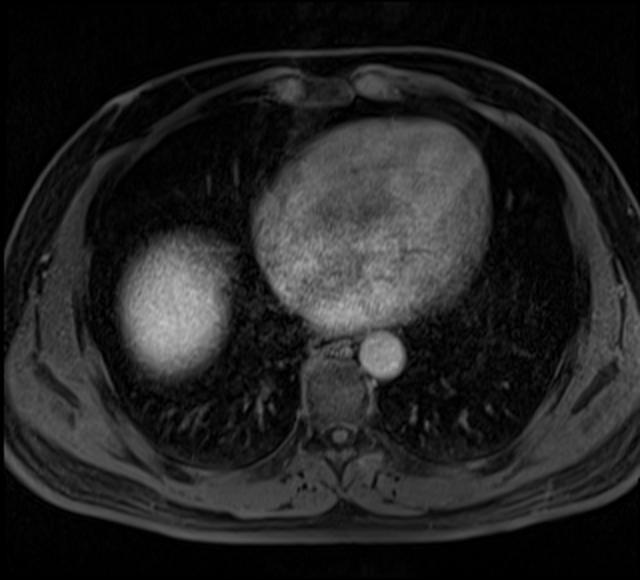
Gadoxetic acid (Gd-EOB-DTPA) enhanced liver MRI, hepatobiliary phase, transverse slice.
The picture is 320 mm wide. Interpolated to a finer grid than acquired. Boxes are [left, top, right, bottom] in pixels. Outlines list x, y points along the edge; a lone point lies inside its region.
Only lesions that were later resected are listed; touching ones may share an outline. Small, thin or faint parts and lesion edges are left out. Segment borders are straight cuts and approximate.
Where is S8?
Outline 166,248 183,252 213,276 219,321 213,337 201,349 150,361 128,327 126,298 138,268 146,258.
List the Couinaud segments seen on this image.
S8.
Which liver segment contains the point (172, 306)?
S8.